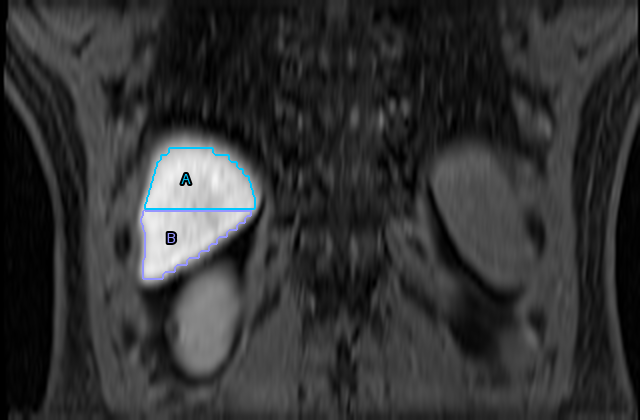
Preoperative liver MRI, hepatobiliary phase (gadoxetate), coronal reconstruction from the axial series, with regions outlined and lettered.
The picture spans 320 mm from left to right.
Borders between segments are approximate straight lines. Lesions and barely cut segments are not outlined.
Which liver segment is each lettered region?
A: S7
B: S6